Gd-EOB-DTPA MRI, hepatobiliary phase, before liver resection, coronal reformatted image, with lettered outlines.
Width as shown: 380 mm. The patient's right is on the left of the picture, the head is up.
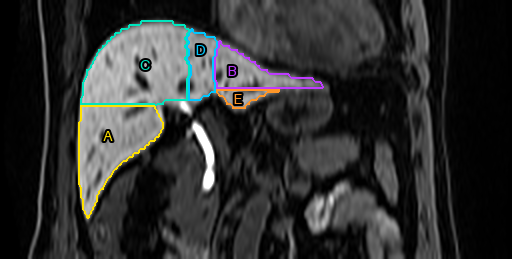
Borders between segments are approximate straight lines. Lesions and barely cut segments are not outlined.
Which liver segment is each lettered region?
A: Couinaud segment V
B: Couinaud segment II
C: Couinaud segment VIII
D: Couinaud segment IV
E: Couinaud segment III